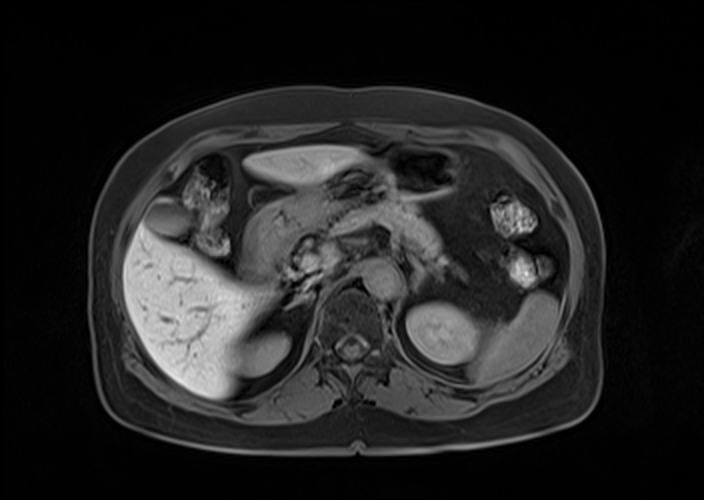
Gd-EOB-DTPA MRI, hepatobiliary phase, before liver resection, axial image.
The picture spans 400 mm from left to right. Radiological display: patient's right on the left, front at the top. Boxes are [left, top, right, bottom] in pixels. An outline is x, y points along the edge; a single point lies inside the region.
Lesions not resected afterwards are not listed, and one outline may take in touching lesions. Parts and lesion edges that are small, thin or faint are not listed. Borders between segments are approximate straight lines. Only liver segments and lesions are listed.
Segment III (left lateral section, inferior) occupies outline 320,144 355,148 363,159 346,165 319,181 309,183 290,183 266,177 246,165 246,158 260,152. Segment V (right anterior section, inferior) occupies outline 140,226 156,238 189,252 228,282 249,292 255,306 253,311 144,345 126,305 122,279 128,248. Segment VI (right posterior section, inferior) is seen at outline 248,312 253,312 249,321 231,344 231,385 221,397 206,397 188,389 170,377 146,349 148,344.
No lesion that was later resected is cut by this slice.